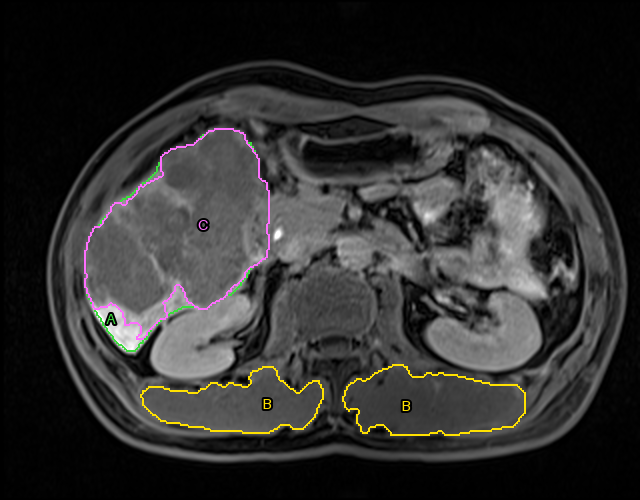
Hepatobiliary-phase MRI of the liver with Gd-EOB-DTPA, transverse slice, with regions outlined and lettered.
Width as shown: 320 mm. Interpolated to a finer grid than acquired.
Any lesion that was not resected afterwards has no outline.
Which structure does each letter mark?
A: liver
B: paraspinal muscle group (erector spinae)
C: hepatic lesion (later resected)